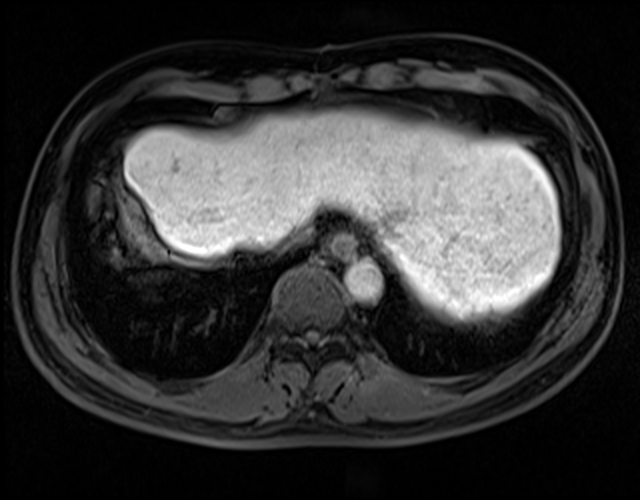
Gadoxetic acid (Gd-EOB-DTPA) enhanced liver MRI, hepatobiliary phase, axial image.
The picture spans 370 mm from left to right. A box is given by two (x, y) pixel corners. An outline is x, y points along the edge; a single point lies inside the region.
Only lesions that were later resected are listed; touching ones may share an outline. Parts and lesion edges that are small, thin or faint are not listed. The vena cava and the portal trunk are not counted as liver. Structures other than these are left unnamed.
Findings:
- Liver: outline (350, 110) (435, 126) (474, 142) (507, 140) (521, 146) (545, 170) (551, 188) (555, 257) (549, 275) (515, 303) (487, 315) (448, 313) (418, 293) (375, 223) (331, 203) (314, 207) (273, 241) (238, 243) (223, 253) (192, 253) (158, 231) (150, 206) (124, 171) (130, 146) (148, 130) (219, 134) (274, 114)
This slice passes through no resected lesion.